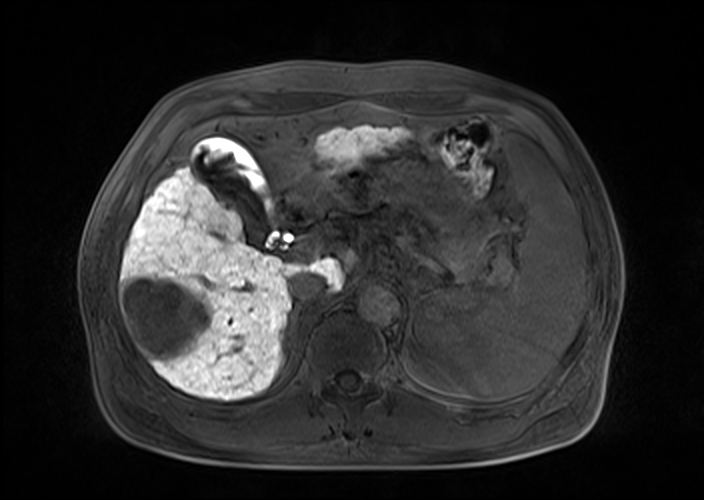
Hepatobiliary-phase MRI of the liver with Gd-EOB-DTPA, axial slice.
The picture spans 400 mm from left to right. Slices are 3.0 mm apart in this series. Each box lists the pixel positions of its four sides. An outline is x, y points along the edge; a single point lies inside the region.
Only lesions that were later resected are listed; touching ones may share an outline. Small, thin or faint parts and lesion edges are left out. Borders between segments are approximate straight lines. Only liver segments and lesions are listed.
Segment I occupies outline (322, 258) (333, 258) (343, 266) (345, 283) (337, 291) (330, 289) (323, 275) (311, 271) (294, 273) (290, 269) (292, 264) (305, 266). Segment III occupies outline (358, 122) (407, 126) (411, 130) (411, 135) (399, 143) (394, 143) (387, 149) (368, 155) (357, 163) (320, 161) (318, 159) (318, 152) (314, 149) (314, 144) (320, 132) (334, 126) (347, 128). Segment V lies at outline (184, 166) (191, 168) (191, 173) (209, 188) (228, 212) (243, 220) (245, 239) (254, 250) (264, 256) (275, 256) (289, 266) (291, 275) (285, 278) (287, 293) (204, 295) (122, 291) (124, 252) (132, 226) (156, 186). Segment VI occupies outline (120, 292) (204, 296) (287, 294) (291, 298) (291, 309) (287, 312) (287, 333) (283, 338) (283, 363) (271, 383) (245, 401) (194, 397) (158, 373) (138, 349) (122, 313). The focal liver lesion lies at outline (146, 274) (169, 278) (191, 290) (203, 302) (211, 318) (207, 331) (173, 361) (162, 361) (146, 353) (132, 339) (122, 313) (124, 286), in segment VI with extension into segment V, longest diameter 54 mm here, hypointense relative to the liver.